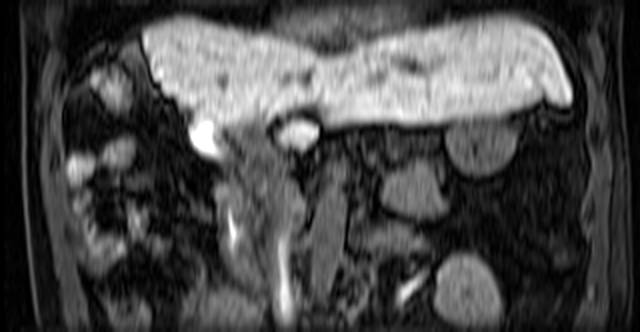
Gadoxetic acid (Gd-EOB-DTPA) enhanced liver MRI, hepatobiliary phase, coronal reconstruction from the axial series.
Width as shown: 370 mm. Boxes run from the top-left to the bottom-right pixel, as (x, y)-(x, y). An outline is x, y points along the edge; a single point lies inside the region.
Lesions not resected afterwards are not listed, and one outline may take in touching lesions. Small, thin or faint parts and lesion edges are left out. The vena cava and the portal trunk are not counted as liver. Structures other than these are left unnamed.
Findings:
- Liver: outline (172, 16) (197, 16) (229, 31) (293, 42) (315, 57) (346, 57) (379, 36) (434, 31) (470, 16) (523, 16) (545, 32) (571, 97) (551, 103) (541, 87) (522, 108) (449, 113) (415, 123) (331, 118) (324, 108) (259, 113) (245, 123) (198, 123) (194, 108) (164, 92) (144, 45) (148, 27) and outline (291, 114) (304, 114) (307, 119) (315, 120) (317, 138) (312, 144) (307, 146) (307, 149) (296, 149) (294, 144) (282, 143) (280, 131) (288, 123)
No lesion that was later resected is cut by this slice.